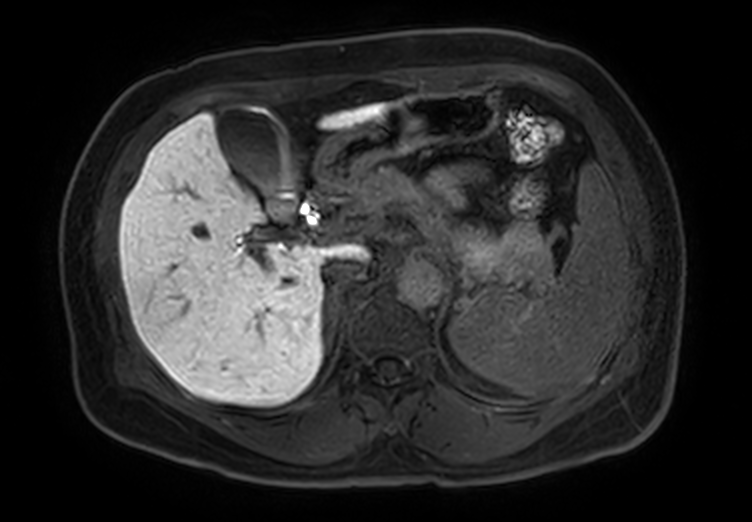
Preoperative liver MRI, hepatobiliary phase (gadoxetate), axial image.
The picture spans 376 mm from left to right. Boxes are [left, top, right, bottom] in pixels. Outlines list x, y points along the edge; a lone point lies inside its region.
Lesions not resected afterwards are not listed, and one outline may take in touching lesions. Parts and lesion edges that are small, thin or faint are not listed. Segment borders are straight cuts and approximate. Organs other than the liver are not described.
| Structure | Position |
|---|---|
| S3 | outline 372,104 381,104 383,109 365,121 335,129 322,127 322,120 326,116 |
| S5 | outline 200,114 211,118 229,173 255,198 263,216 241,236 241,249 265,264 270,246 315,248 323,254 319,281 122,273 124,202 152,148 |
| S6 | outline 122,274 321,282 321,359 315,375 297,395 281,403 234,403 190,391 166,371 138,335 |
No lesion that was later resected is cut by this slice.